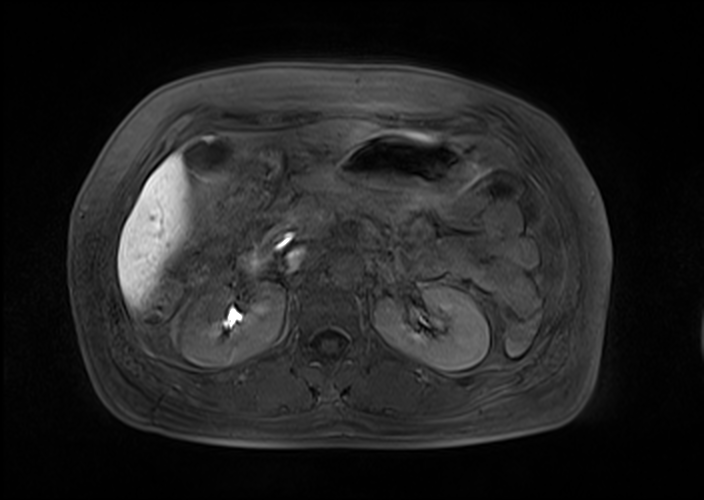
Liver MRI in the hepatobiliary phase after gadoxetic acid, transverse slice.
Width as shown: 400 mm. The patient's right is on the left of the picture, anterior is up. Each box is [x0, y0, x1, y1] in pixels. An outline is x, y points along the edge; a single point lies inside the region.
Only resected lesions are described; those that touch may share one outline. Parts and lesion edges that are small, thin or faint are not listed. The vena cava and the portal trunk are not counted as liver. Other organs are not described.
The liver is seen at outline 170,156 181,160 187,178 191,225 185,237 161,262 159,279 145,301 139,307 132,307 126,301 118,271 120,238 148,176. Right paraspinal musculature: (264, 390). The left paraspinal musculature lies at (387, 386).